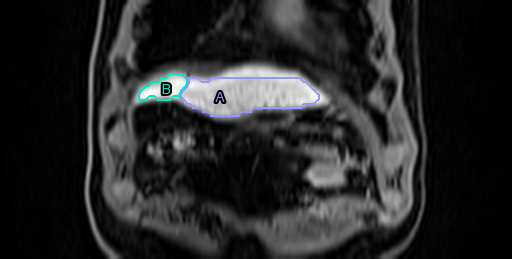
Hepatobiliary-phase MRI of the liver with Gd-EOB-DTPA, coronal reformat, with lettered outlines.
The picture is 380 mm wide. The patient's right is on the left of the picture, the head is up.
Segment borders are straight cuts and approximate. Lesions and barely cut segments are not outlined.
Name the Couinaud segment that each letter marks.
A: segment III
B: segment IV